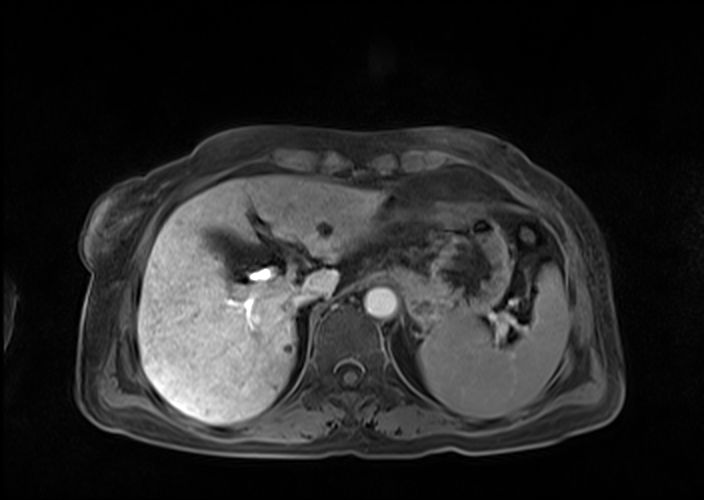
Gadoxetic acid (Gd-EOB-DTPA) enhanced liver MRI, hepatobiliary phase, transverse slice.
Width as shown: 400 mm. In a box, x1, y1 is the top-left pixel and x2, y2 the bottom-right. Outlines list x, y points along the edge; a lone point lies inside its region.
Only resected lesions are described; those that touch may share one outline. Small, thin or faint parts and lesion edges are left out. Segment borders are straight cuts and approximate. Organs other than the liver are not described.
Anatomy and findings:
- Segment 1: outline 322,268 339,270 339,281 333,293 319,297 304,295 302,286 306,278
- Segment 3: outline 268,176 303,176 352,190 385,190 385,199 367,227 341,254 341,259 337,263 328,263 317,255 310,255 299,237 286,239 272,233 270,222 276,221 276,210
- Segment 4: outline 256,176 267,176 269,180 275,221 266,221 257,213 247,214 247,221 253,226 255,245 229,231 210,231 202,241 164,223 186,198 232,178
- Segment 5: outline 164,224 223,250 223,273 240,292 261,296 274,284 287,290 281,307 272,305 136,325 136,306 140,305 146,262
- Segment 6: outline 272,306 283,308 295,328 295,353 281,389 259,413 237,423 206,423 170,405 146,377 136,335 138,324
No resected lesion lies on this slice.